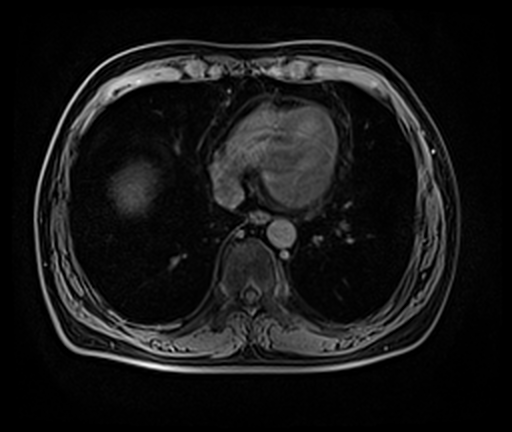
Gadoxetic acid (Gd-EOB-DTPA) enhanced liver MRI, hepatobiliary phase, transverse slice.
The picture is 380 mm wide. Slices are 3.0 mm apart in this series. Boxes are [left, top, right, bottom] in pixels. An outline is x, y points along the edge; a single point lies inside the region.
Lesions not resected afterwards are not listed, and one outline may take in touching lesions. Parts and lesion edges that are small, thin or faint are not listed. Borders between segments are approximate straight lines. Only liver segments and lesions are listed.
Segment 8 occupies [118, 170, 147, 207].
This slice passes through no resected lesion.